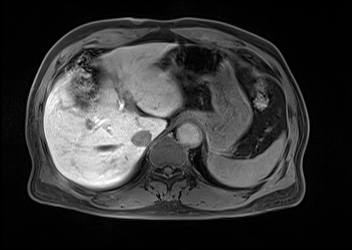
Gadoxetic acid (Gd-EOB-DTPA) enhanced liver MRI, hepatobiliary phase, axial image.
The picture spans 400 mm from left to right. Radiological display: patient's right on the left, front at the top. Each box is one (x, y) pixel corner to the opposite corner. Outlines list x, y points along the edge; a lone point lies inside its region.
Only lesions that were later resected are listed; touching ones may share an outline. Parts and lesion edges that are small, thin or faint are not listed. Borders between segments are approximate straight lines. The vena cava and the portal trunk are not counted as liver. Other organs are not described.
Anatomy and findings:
- Liver: (43, 43) to (183, 189)
- Spleen: outline 283,132 285,134 285,140 281,145 279,157 263,177 256,179 250,185 233,185 224,181 208,165 208,158 210,157 221,157 233,162 252,160 263,154
No resected lesion lies on this slice.